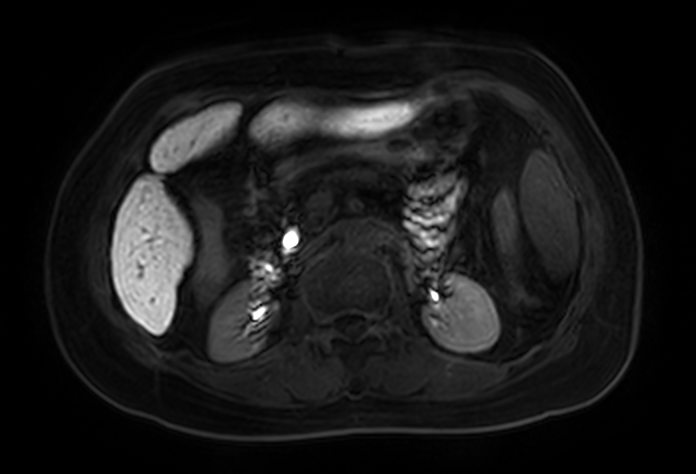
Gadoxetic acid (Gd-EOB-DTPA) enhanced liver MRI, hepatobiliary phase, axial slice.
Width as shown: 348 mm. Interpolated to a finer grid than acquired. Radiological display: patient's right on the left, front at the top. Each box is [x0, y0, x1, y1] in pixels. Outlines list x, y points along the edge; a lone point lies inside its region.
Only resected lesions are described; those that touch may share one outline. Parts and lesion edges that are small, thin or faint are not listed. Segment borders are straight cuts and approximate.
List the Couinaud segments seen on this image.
Couinaud segments III, IV, V and VI.
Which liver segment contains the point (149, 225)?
Couinaud segment V.